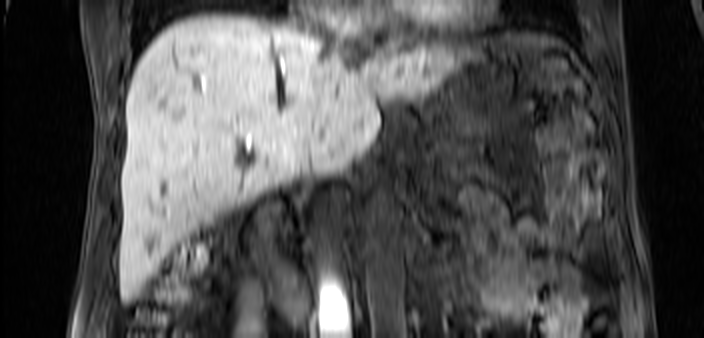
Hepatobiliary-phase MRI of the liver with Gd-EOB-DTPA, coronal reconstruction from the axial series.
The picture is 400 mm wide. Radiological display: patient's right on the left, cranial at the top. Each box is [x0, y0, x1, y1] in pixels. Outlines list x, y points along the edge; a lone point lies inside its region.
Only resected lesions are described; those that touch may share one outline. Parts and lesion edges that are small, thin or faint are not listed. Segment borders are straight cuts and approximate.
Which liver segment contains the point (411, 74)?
Segment II (left lateral section, superior).
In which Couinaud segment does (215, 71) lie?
Segment VIII (right anterior section, superior).
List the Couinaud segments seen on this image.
Segments I, II, IV, V and VIII.
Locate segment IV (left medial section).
Outline 285,26 294,26 301,37 306,37 309,42 316,42 321,48 321,57 301,57 296,51 294,38 284,30 and outline 331,53 333,53 331,61 337,64 341,77 337,78 335,83 329,83 324,94 318,94 324,77 326,58 328,58.
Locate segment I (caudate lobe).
Outline 342,74 362,79 365,93 377,107 379,130 373,146 344,173 298,173 290,162 292,149 279,147 278,143 286,132 304,130 306,117 314,109 318,95 324,95 328,85 335,84.